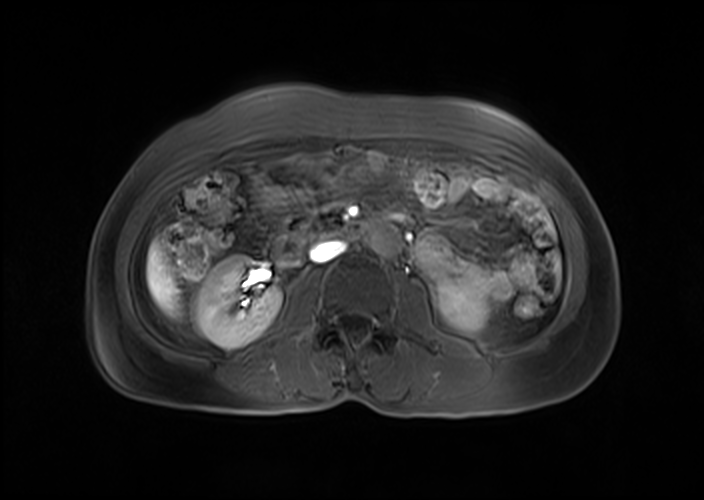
Hepatobiliary-phase MRI of the liver with Gd-EOB-DTPA, transverse slice.
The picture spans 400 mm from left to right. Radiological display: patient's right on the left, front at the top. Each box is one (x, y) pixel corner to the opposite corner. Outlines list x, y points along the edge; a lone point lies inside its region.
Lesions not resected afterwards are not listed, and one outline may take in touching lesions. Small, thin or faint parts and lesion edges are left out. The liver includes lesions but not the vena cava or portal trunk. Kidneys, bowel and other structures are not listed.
The liver occupies outline 154,244 157,244 159,248 167,277 175,290 175,299 177,300 175,313 158,305 152,297 152,290 148,281 148,256. The right paraspinal muscle group lies at (296, 371). Left paraspinal muscle group: (410, 373).
This slice passes through no resected lesion.